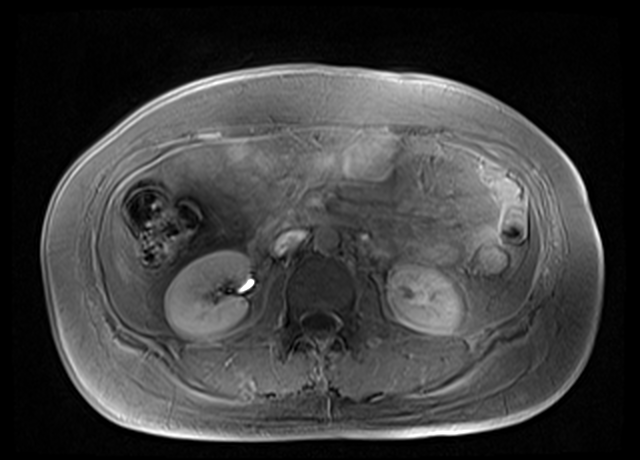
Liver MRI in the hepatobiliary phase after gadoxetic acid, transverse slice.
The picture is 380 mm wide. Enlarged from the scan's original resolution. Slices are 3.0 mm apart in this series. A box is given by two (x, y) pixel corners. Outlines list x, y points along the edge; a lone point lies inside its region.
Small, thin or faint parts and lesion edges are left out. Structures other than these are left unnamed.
Right paraspinal muscle group (erector spinae): outline (186, 348) (227, 350) (230, 354) (238, 350) (273, 348) (284, 364) (294, 354) (303, 356) (309, 364) (309, 373) (297, 393) (263, 397) (228, 393) (208, 387) (192, 377) (178, 351). The left paraspinal muscle group (erector spinae) occupies outline (386, 340) (400, 344) (463, 344) (467, 355) (441, 381) (407, 395) (376, 395) (369, 399) (346, 397) (330, 377) (332, 362) (346, 352) (351, 354) (354, 362) (359, 362) (362, 346) (381, 346).